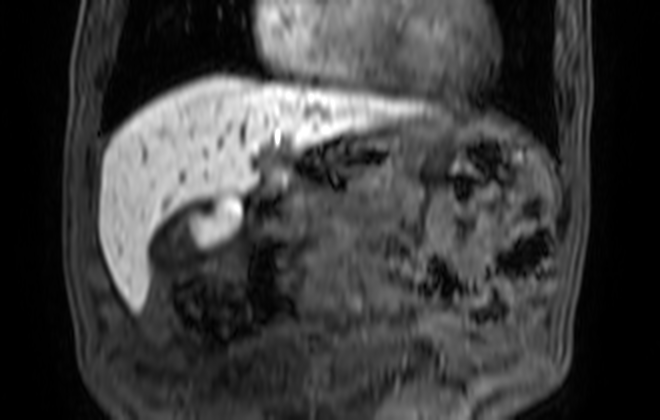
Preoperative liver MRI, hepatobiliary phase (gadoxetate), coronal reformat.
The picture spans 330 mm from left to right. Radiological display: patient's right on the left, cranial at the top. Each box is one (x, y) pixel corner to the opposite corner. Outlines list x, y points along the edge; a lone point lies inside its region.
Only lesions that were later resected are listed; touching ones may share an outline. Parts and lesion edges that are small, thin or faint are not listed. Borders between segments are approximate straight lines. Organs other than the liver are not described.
Findings:
- S2: (256, 84) to (435, 147)
- S4: (180, 76) to (261, 199)
- S5: (100, 180) to (185, 307)
- S8: (102, 84) to (191, 179)
No lesion that was later resected is cut by this slice.